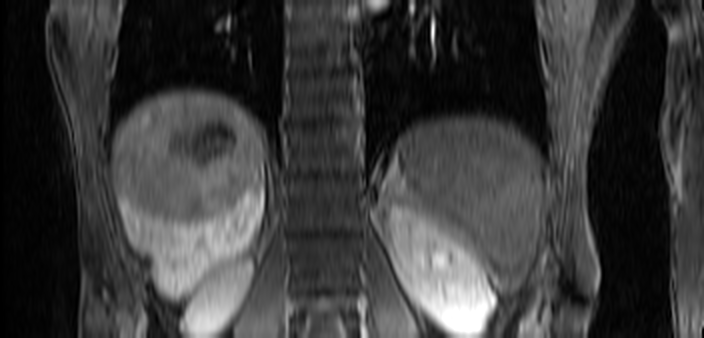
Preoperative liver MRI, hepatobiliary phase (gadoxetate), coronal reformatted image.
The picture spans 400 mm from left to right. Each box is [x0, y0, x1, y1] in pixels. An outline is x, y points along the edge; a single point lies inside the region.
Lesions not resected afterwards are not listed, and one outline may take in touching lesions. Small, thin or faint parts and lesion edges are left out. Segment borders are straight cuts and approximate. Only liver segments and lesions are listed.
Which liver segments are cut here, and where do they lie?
Segment VI lies at outline 263,200 261,220 257,223 259,236 251,239 253,252 245,252 234,263 207,263 191,289 181,291 180,300 162,299 152,278 150,254 138,252 132,246 118,209 120,201. Segment VII occupies outline 171,90 228,95 239,111 259,117 267,143 259,165 262,200 118,199 116,165 110,159 120,122 135,106. The lesion lies at outline 169,95 226,100 235,111 257,117 263,135 253,151 259,154 255,167 261,188 238,216 220,216 204,226 175,226 163,216 135,216 122,204 112,172 118,133 133,111 150,111, located in segment VII with extension into segment VI, measuring 91 mm on this slice, hypointense relative to the liver.